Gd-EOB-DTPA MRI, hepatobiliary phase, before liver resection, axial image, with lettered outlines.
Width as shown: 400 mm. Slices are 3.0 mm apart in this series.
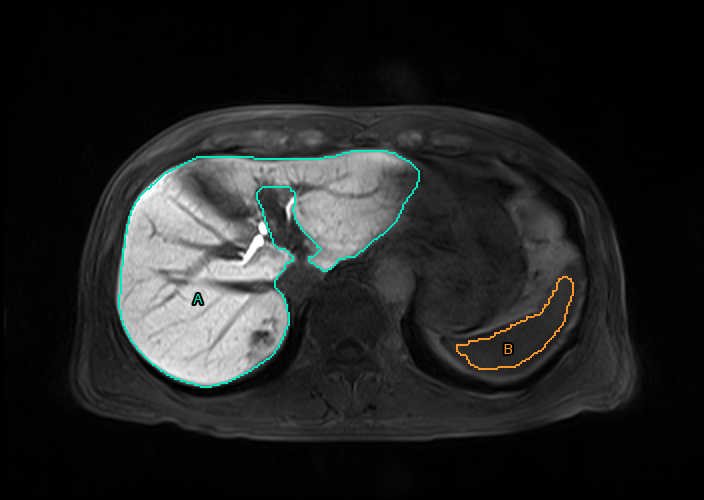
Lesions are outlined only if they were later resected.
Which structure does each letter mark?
A: liver
B: spleen